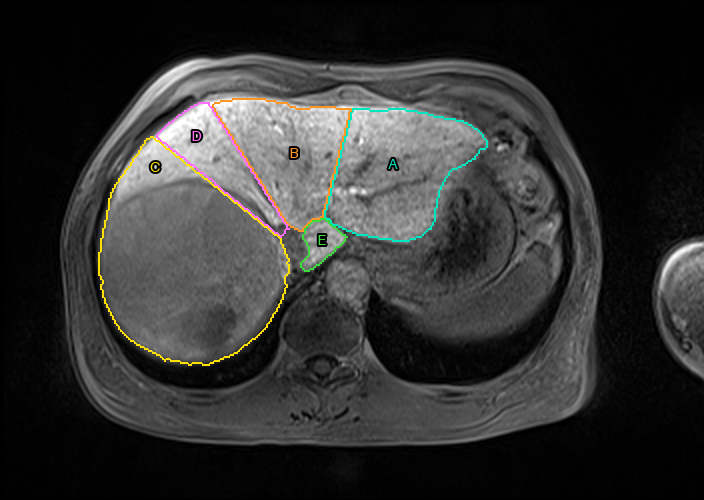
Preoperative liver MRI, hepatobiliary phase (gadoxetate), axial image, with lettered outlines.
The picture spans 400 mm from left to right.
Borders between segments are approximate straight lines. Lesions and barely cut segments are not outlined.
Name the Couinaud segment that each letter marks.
A: Couinaud segment II
B: Couinaud segment IV
C: Couinaud segment VII
D: Couinaud segment VIII
E: Couinaud segment I